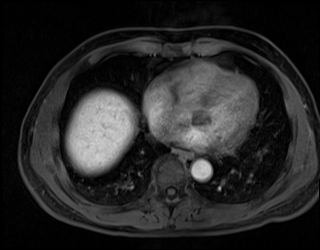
Gd-EOB-DTPA MRI, hepatobiliary phase, before liver resection: 6 axial slices through the liver, ordered from head to feet.
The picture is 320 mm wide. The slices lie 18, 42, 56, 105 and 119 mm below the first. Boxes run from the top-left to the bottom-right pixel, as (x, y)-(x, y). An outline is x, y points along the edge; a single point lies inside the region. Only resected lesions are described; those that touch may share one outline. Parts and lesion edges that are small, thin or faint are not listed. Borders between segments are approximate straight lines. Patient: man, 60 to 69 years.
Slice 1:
Seen here: segments IV, VII and VIII.
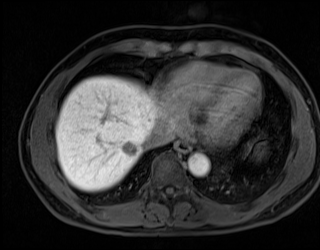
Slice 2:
Seen here: segments IV, VII and VIII. Lesion at (122, 141)-(137, 156), lying in segment VII, 17 mm across on this slice, darker than the surrounding parenchyma.
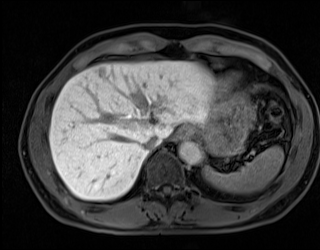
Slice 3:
Seen here: segments I, II, IV, VII and VIII.
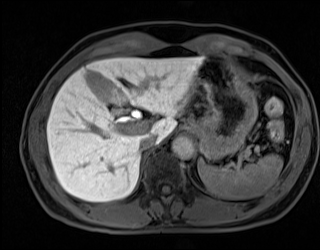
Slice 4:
Seen here: segments I, III, IV, V and VI.
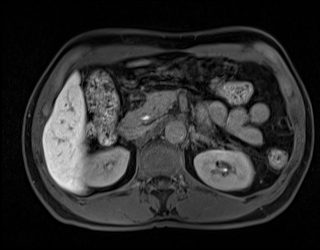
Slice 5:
Seen here: segments V and VI.
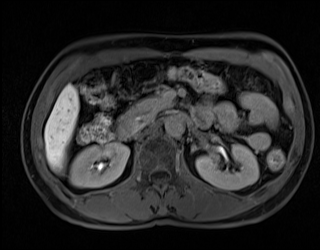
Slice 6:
Seen here: the liver.
Impression: lesion in segment VII, up to 18 mm across; later resected. Histology of the resected specimen: hepatocellular carcinoma. Pathology of the surrounding liver: fibrosis or cirrhosis.